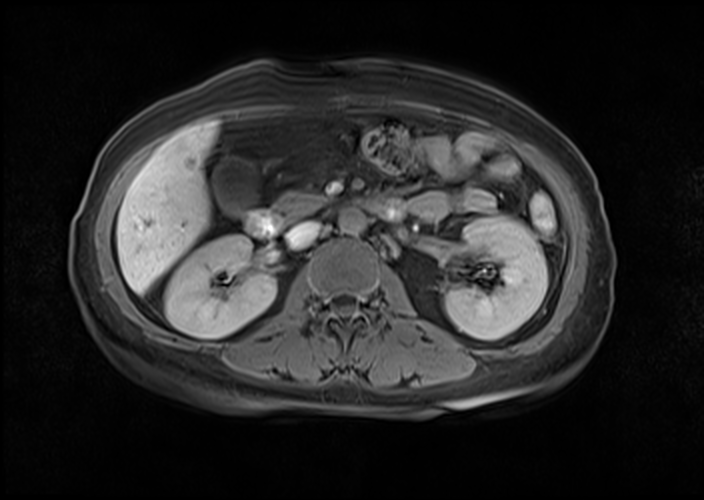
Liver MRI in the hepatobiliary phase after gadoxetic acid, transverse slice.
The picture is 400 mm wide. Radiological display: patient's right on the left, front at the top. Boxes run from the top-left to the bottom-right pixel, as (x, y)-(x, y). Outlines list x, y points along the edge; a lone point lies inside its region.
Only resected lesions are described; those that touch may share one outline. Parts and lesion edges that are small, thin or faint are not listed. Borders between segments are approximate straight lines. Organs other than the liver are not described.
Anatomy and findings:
- Segment 5: (167, 208)
- Liver lesion: (184, 154)-(195, 171); located in segment 5; 9 mm across on this slice; hypointense relative to the liver